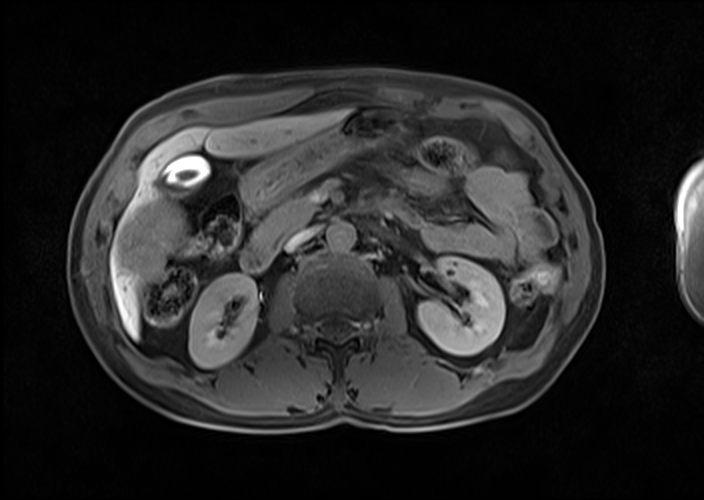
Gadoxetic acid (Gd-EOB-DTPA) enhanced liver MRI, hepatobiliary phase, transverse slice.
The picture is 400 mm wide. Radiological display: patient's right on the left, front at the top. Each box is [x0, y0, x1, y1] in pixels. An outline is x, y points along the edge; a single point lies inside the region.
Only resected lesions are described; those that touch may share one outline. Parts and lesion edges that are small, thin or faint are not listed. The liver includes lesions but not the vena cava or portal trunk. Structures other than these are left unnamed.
Liver: outline 342,108 349,108 343,119 257,157 218,157 206,149 204,139 199,149 167,160 155,178 155,189 185,212 187,229 165,269 139,286 141,321 139,335 132,339 116,307 110,252 118,220 138,191 144,158 188,128 233,128 264,118 315,116. The right paraspinal muscle group (erector spinae) occupies [212, 352, 327, 411]. The left paraspinal muscle group (erector spinae) lies at [344, 346, 459, 413]. Liver lesion: [116, 198, 187, 277], 50 mm across on this slice, hypointense to the surrounding liver.